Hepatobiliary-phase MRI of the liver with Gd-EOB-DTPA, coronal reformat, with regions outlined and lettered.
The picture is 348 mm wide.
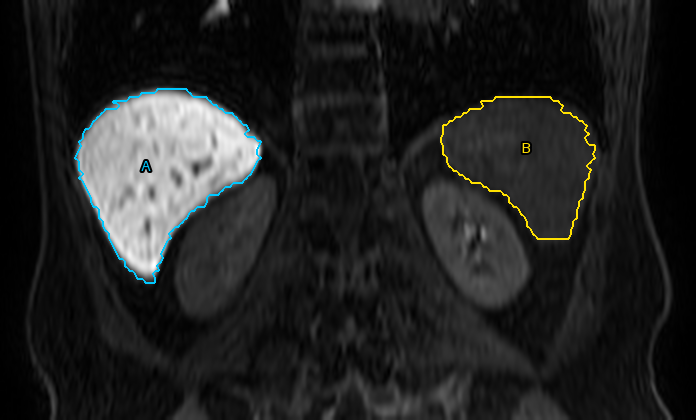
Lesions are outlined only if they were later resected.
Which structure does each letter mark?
A: liver
B: spleen